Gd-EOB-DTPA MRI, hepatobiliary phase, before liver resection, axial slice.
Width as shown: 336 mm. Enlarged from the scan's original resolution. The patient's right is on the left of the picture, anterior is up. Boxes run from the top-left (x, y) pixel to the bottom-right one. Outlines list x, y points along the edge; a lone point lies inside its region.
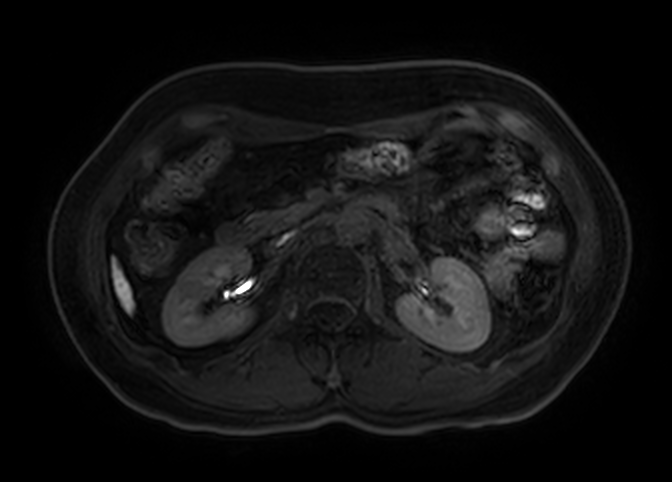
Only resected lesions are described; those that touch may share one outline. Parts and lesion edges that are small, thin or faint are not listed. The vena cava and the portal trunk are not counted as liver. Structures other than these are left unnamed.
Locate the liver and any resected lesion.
The liver occupies outline 114,266 121,272 121,275 123,276 123,279 125,280 125,283 127,284 129,291 131,292 131,301 133,302 131,309 126,309 124,307 124,304 122,303 122,300 120,299 118,292 116,291 116,284 114,283.
No lesion that was later resected is cut by this slice.